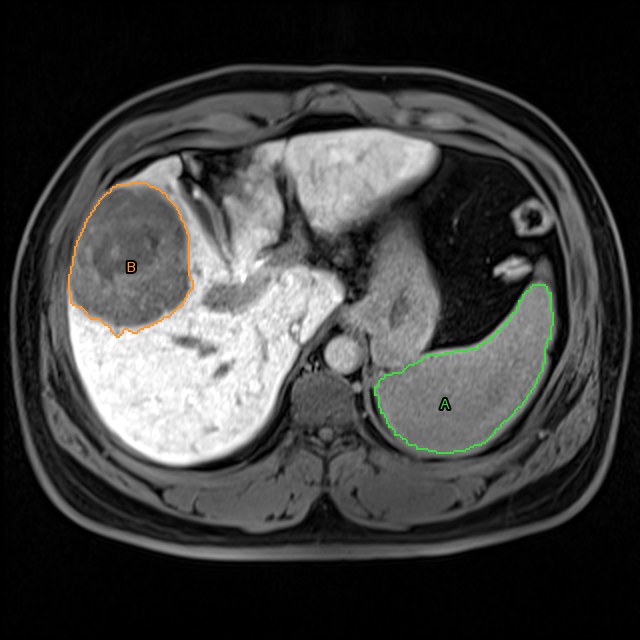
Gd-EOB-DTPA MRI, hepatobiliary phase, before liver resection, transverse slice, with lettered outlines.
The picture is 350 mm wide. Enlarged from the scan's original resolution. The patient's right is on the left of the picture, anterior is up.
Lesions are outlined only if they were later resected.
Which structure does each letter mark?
A: spleen
B: lesion (later resected)